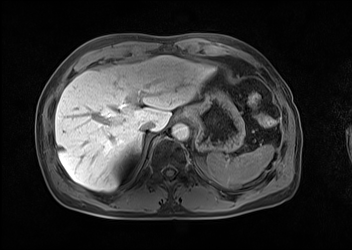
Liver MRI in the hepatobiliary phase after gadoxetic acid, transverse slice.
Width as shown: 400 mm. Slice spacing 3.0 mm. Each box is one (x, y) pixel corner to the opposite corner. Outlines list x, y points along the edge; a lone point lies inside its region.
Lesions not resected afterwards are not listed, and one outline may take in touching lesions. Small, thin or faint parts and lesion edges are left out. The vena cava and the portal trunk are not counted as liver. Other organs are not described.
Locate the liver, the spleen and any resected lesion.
The liver lies at outline 159,55 214,64 218,68 193,97 170,110 163,128 152,131 152,121 143,124 139,153 128,156 125,167 117,174 115,189 103,192 78,184 62,164 55,139 54,114 64,88 78,75 100,66 138,63. The spleen lies at outline 265,145 272,146 271,159 256,176 249,178 248,180 239,182 219,180 208,168 207,158 209,154 220,154 225,160 230,162 235,160 236,158 244,156 245,154 255,152 257,149.
This slice passes through no resected lesion.